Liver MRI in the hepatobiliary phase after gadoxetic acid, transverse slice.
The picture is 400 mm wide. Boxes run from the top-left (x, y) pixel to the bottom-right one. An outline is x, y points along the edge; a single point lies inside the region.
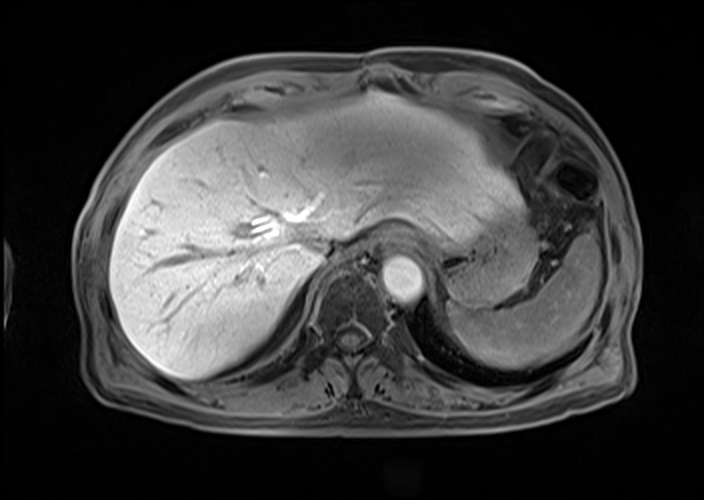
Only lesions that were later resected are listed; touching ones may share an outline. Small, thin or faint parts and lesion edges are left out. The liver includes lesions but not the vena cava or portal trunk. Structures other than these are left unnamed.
The liver occupies outline 370,92 387,92 465,124 489,157 509,172 525,211 455,249 436,243 403,217 360,227 351,239 312,239 321,263 293,288 273,327 239,359 197,379 158,371 124,333 108,287 116,226 150,160 216,120 271,124 310,108 349,106. The spleen occupies outline 580,236 591,236 599,246 599,287 595,288 591,309 567,341 536,355 535,359 511,363 484,359 460,341 450,325 450,310 503,312 531,302 552,283 556,272 568,259 570,246.
This slice passes through no resected lesion.